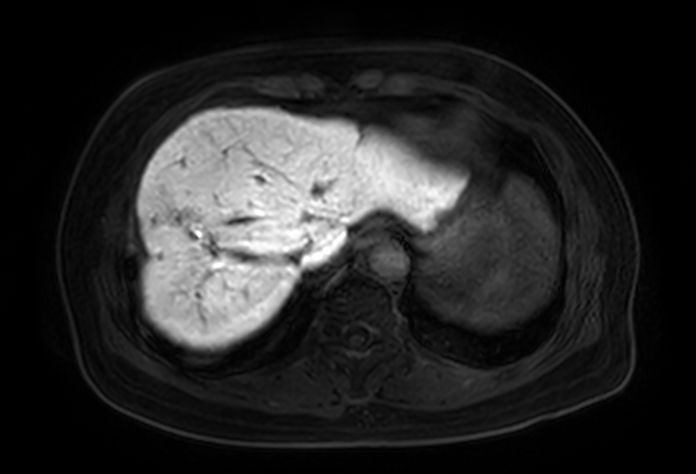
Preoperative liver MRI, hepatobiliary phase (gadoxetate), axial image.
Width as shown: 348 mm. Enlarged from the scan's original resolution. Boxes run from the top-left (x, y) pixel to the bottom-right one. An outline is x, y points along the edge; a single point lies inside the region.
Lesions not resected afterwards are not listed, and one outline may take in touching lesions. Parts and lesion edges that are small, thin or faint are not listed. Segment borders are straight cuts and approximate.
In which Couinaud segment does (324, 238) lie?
S1.
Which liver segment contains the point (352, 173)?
S2.
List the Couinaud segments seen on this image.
S1, S2, S4, S7 and S8.